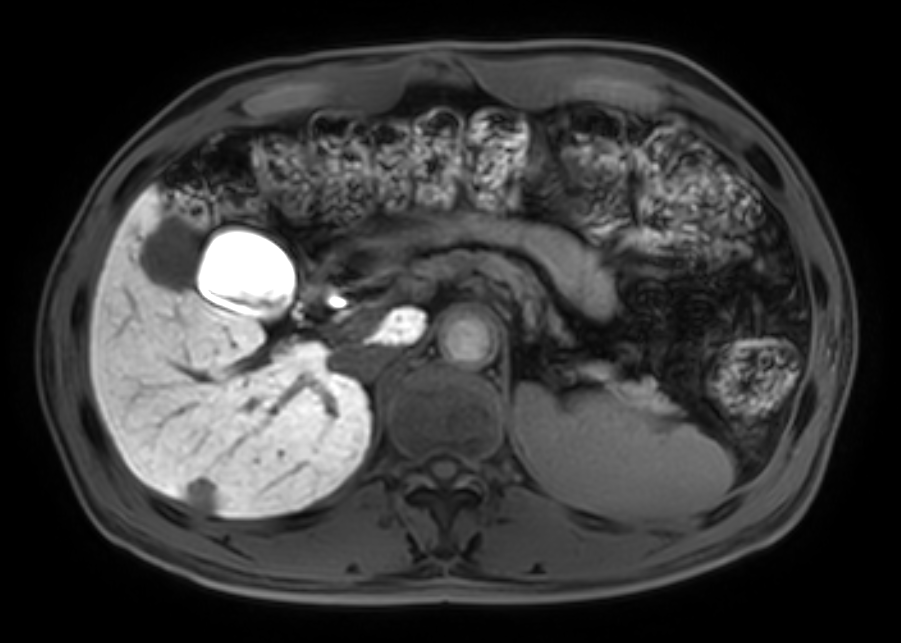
Liver MRI in the hepatobiliary phase after gadoxetic acid, transverse slice.
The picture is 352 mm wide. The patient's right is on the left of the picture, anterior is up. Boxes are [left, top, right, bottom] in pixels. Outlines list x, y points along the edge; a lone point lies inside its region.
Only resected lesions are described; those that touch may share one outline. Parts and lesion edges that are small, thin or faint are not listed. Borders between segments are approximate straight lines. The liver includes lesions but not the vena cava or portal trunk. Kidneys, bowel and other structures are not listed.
Anatomy and findings:
- Liver: [90, 192, 369, 517] and [373, 307, 425, 345]
- Spleen: [515, 382, 729, 511]
No resected lesion lies on this slice.